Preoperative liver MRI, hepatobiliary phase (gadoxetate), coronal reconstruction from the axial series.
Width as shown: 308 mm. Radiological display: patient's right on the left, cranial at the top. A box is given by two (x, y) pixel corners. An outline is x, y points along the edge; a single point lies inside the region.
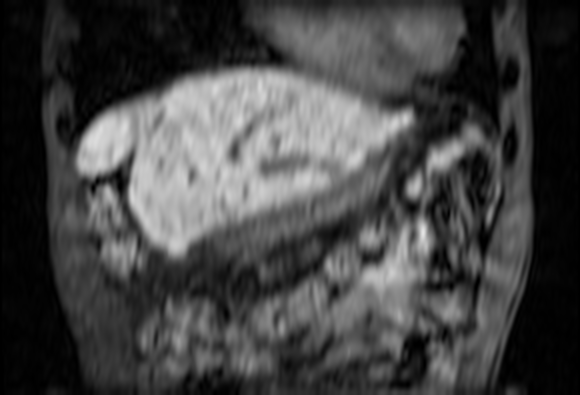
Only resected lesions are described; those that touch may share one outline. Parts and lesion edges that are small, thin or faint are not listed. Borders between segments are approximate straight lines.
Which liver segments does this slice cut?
Segments II, III and IV.
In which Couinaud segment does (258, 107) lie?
Segment II.